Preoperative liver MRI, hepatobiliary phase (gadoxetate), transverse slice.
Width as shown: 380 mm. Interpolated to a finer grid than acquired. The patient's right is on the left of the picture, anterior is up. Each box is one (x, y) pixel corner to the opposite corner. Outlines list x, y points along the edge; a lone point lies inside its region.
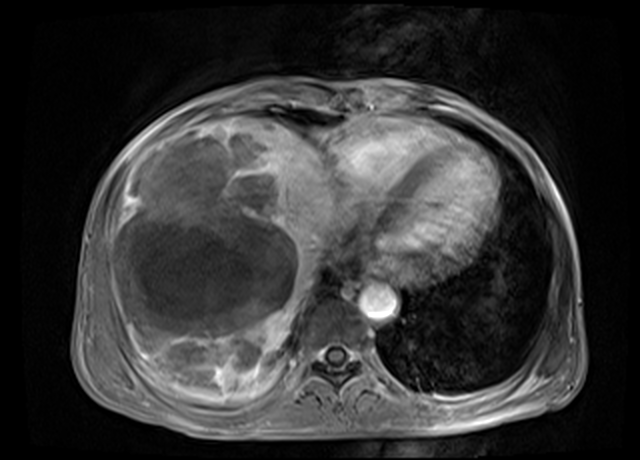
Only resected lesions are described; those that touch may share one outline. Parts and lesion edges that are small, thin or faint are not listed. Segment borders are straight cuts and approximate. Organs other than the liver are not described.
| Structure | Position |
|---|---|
| segment VII | (108, 226) to (329, 399) |
| segment VIII | (112, 118) to (337, 237) |
| lesion | (108, 118) to (335, 397); located in segments VII and VIII; 170 mm across on this slice |